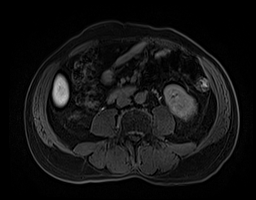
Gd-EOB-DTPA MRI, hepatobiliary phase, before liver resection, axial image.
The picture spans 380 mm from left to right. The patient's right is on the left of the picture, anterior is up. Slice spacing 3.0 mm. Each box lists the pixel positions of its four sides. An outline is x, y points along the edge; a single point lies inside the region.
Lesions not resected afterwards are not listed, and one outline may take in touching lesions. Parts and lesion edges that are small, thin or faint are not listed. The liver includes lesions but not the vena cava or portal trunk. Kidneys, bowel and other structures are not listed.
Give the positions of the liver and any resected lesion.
Liver: outline (58, 76) (63, 78) (67, 87) (67, 97) (65, 102) (62, 104) (58, 104) (54, 99) (54, 84).
No lesion that was later resected is cut by this slice.